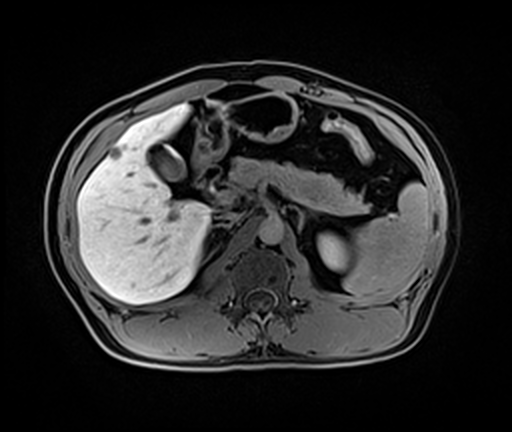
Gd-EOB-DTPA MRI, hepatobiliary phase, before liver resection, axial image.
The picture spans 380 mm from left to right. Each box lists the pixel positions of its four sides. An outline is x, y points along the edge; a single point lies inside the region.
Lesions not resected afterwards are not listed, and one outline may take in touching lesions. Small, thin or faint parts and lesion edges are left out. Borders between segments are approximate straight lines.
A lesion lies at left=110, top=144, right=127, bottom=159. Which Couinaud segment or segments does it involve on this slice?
S5.
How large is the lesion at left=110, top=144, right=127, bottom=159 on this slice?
About 16 mm.
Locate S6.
Outline (160, 218) (209, 218) (191, 279) (177, 293) (145, 303) (128, 303) (110, 295) (94, 279) (82, 259) (80, 222) (135, 222).
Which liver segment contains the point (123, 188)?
S5.
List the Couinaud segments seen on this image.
S4, S5 and S6.
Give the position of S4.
Outline (180, 104) (187, 106) (187, 113) (181, 123) (169, 135) (154, 141) (151, 145) (146, 145) (141, 139) (128, 131) (134, 124).
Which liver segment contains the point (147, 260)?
S6.